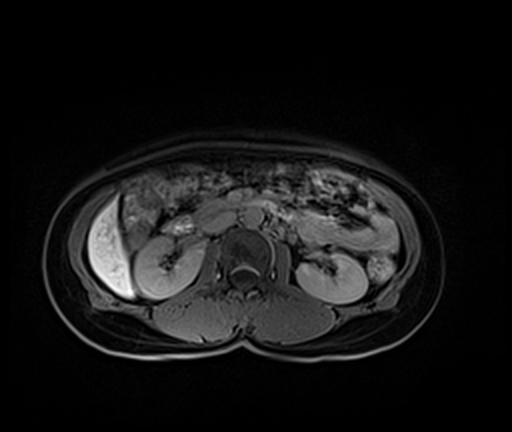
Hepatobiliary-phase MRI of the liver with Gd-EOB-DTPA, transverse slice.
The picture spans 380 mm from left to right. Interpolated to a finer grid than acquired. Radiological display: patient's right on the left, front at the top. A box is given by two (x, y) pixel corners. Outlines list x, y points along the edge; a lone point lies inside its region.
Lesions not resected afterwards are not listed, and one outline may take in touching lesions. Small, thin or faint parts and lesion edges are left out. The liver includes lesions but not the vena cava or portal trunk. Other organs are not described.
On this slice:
- Liver: outline (112, 202) (117, 206) (115, 227) (121, 251) (127, 260) (129, 283) (133, 292) (129, 297) (114, 291) (94, 271) (88, 251) (92, 224)
- Right back muscle group (paraspinal): outline (198, 298) (209, 298) (214, 302) (239, 302) (241, 311) (229, 335) (219, 341) (190, 341) (164, 333) (156, 323) (156, 306) (183, 304)
- Left back muscle group (paraspinal): outline (274, 298) (331, 308) (337, 316) (335, 325) (323, 335) (307, 341) (264, 337) (256, 331) (248, 315) (248, 306) (254, 302) (271, 302)
No resected lesion lies on this slice.